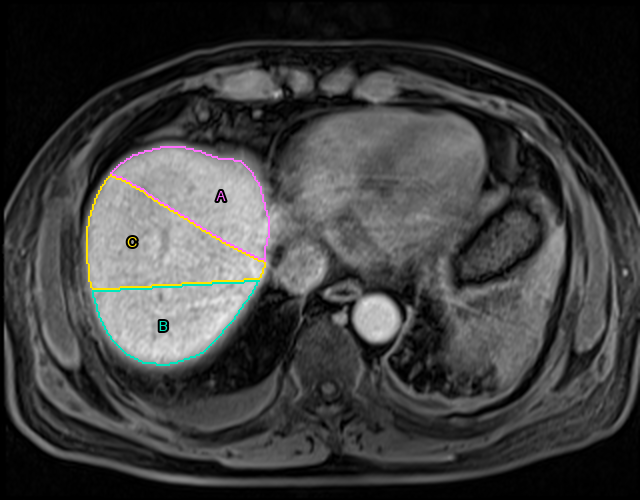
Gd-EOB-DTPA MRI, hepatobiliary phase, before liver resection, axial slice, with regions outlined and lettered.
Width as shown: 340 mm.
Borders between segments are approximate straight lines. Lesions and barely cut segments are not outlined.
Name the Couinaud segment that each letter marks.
A: Couinaud segment IV
B: Couinaud segment VII
C: Couinaud segment VIII